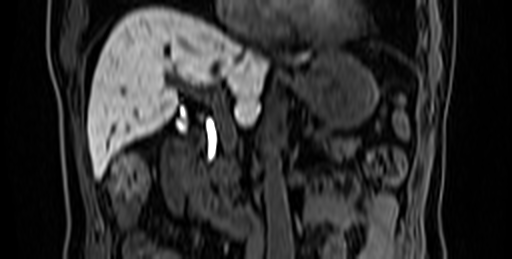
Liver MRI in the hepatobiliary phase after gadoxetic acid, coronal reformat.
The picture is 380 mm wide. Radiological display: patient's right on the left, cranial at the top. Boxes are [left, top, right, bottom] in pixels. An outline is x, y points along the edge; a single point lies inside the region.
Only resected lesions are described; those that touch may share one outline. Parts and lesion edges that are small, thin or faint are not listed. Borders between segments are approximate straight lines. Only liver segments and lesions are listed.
Couinaud segment I is seen at outline 239,85 253,89 259,98 259,112 253,124 238,124 236,120 234,98. Couinaud segment II is seen at outline 234,45 237,45 241,57 244,57 246,53 253,53 255,57 263,57 267,61 267,71 260,88 249,88 246,84 239,84 236,88 232,87 230,78 234,67 232,59. Couinaud segment IV is seen at outline 218,32 222,36 226,36 228,40 233,41 233,51 231,53 233,67 229,80 221,80 218,76 218,61 220,59. Couinaud segment V: outline 93,81 173,81 171,87 175,90 177,98 171,116 152,133 146,133 144,137 134,137 126,145 120,145 111,154 100,177 94,172 88,140 88,106. Couinaud segment VIII occupies outline 149,4 176,8 179,12 196,16 204,24 210,24 212,28 217,29 219,59 216,80 94,80 100,53 112,29 120,23 123,16 127,16 135,8 146,8.
No resected lesion lies on this slice.